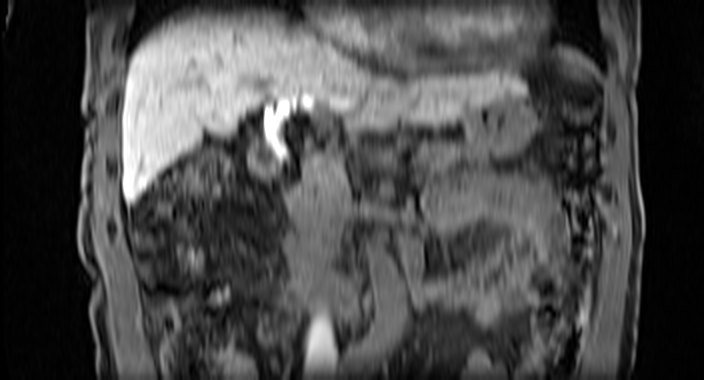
Hepatobiliary-phase MRI of the liver with Gd-EOB-DTPA, coronal reformatted image.
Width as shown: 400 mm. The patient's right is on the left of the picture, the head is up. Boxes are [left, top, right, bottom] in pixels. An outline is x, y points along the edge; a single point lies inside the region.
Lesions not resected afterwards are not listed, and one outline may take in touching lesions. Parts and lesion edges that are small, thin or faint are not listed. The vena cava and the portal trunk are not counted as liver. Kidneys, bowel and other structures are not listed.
The liver occupies outline 187,5 274,5 293,32 306,32 351,69 365,69 392,84 413,74 518,74 529,88 524,99 459,115 446,126 407,126 397,120 394,131 364,136 349,136 344,117 326,110 258,105 237,117 234,136 205,131 127,205 122,106 128,59 141,37.
No resected lesion lies on this slice.